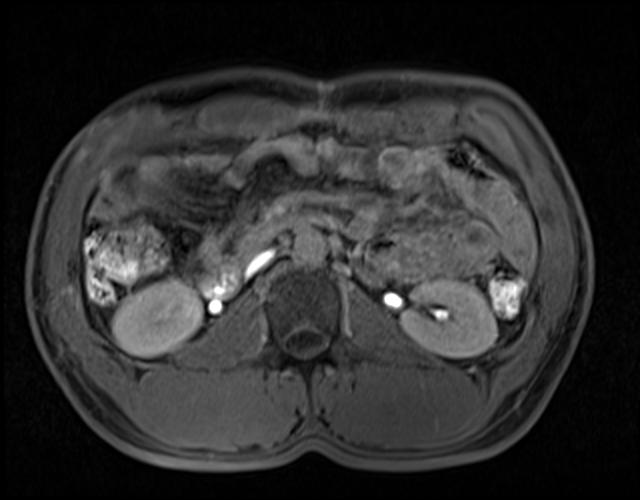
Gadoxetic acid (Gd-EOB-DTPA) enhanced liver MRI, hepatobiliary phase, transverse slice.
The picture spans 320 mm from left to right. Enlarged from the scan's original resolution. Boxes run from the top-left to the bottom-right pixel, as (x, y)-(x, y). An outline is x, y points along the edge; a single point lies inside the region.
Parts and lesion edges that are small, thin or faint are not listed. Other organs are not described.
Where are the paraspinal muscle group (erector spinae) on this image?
The right paraspinal muscle group (erector spinae) lies at (134, 372)-(301, 449). The left paraspinal muscle group (erector spinae) is seen at (314, 362)-(479, 443).